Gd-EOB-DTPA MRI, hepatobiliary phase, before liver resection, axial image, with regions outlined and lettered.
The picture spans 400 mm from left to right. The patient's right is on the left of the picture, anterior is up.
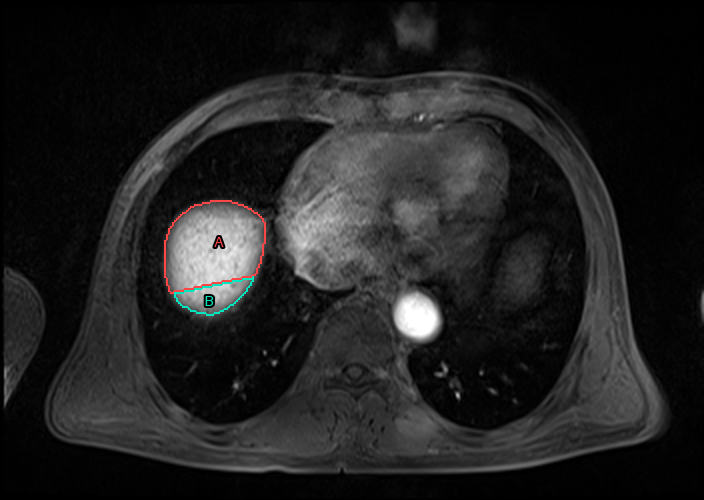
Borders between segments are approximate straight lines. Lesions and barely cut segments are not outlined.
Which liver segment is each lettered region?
A: segment 8
B: segment 7